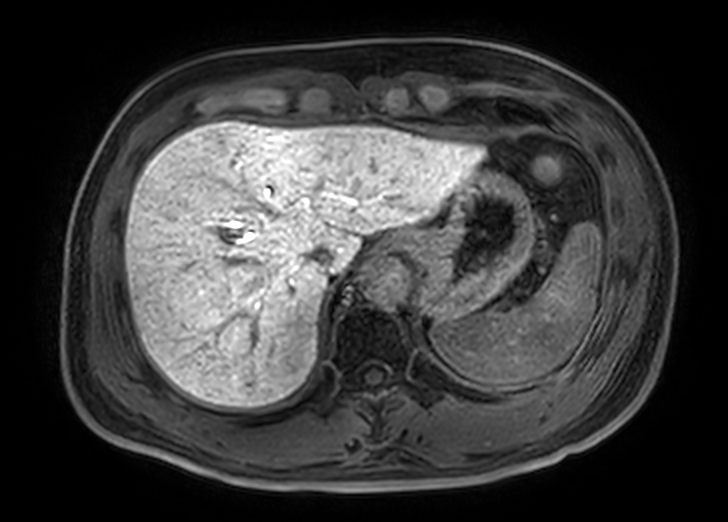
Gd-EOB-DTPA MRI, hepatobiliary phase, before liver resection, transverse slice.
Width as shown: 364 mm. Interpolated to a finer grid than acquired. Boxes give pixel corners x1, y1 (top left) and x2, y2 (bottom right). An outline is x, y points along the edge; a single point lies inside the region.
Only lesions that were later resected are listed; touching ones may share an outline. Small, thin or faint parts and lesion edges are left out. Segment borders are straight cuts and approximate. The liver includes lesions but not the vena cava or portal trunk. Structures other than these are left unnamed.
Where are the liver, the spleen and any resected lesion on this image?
The liver occupies x1=126 y1=122 x2=481 y2=405. The spleen lies at outline 586,222 597,228 597,279 591,288 589,321 585,322 577,345 555,367 544,369 531,379 486,379 454,367 434,343 432,330 446,322 507,316 508,312 525,310 560,263 568,236.